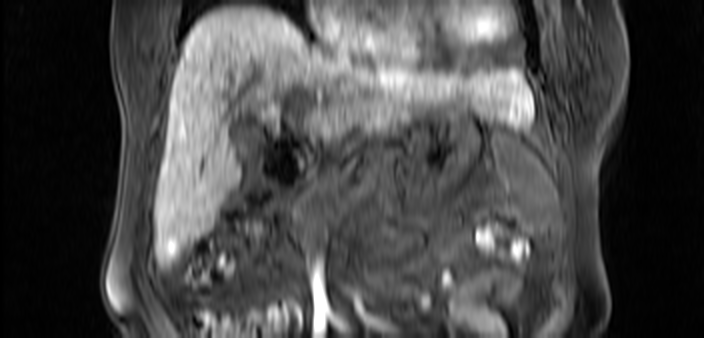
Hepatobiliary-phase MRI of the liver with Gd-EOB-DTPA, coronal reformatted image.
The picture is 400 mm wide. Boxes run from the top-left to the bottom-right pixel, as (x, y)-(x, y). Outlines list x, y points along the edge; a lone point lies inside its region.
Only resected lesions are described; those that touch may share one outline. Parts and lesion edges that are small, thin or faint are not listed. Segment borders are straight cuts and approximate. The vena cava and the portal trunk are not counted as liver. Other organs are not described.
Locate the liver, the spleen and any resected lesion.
The liver occupies outline (236, 0) (288, 21) (313, 58) (369, 74) (484, 74) (499, 63) (518, 63) (535, 96) (533, 120) (503, 126) (470, 99) (445, 99) (372, 131) (313, 136) (304, 122) (324, 109) (322, 99) (283, 99) (280, 126) (259, 126) (258, 112) (245, 110) (227, 133) (241, 183) (203, 236) (167, 268) (156, 257) (156, 207) (170, 91) (194, 27). The spleen occupies (496, 137)-(559, 221).